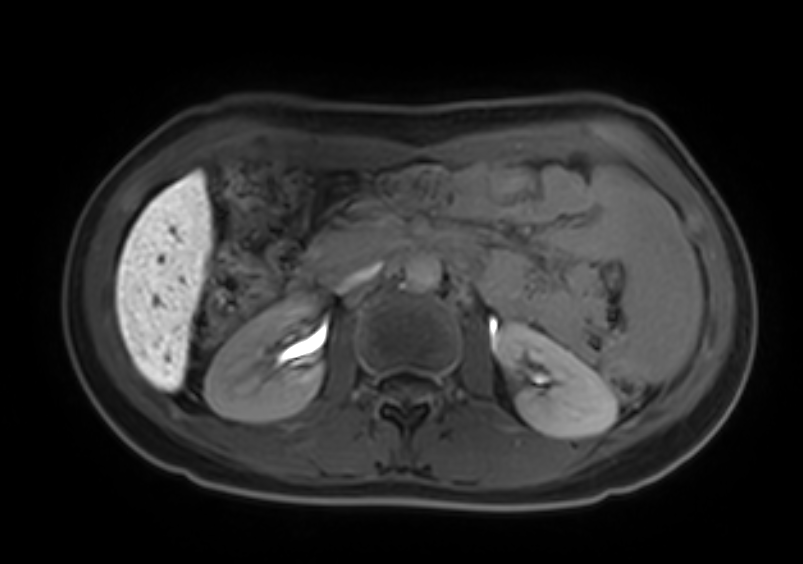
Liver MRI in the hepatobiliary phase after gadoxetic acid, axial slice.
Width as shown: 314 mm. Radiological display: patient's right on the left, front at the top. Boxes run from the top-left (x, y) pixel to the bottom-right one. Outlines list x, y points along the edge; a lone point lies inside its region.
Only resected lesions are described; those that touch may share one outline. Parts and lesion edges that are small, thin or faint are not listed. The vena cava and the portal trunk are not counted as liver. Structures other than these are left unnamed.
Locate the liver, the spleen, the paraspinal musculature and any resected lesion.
The liver is seen at outline 193,174 201,177 207,200 209,247 188,325 182,376 167,388 141,371 127,346 117,308 117,283 127,243 145,210. The spleen occupies outline 600,168 626,172 664,207 694,271 697,322 685,353 673,369 660,375 645,374 634,355 629,316 621,300 628,259 594,187 594,174. Right paraspinal musculature: (345, 444). The left paraspinal musculature lies at outline 459,403 465,403 479,426 497,436 531,433 557,441 571,450 575,460 553,476 525,483 440,480 431,467 416,466 419,437.
No lesion that was later resected is cut by this slice.